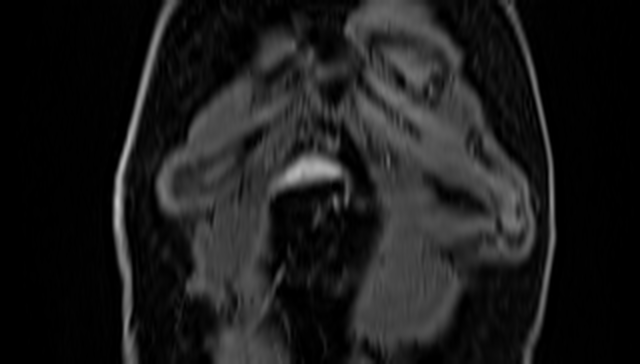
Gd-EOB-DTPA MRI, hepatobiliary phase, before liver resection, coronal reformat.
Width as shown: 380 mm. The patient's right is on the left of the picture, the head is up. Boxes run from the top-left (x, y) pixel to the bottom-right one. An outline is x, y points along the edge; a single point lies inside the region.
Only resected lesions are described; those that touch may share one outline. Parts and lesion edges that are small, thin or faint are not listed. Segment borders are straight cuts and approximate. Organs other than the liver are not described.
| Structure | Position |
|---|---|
| segment 2 | (282, 157) to (339, 181) |
No lesion that was later resected is cut by this slice.